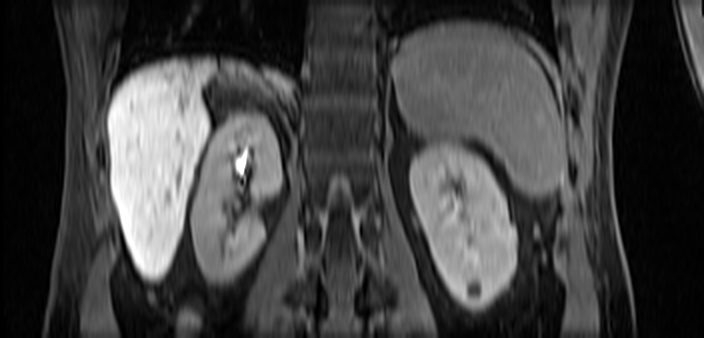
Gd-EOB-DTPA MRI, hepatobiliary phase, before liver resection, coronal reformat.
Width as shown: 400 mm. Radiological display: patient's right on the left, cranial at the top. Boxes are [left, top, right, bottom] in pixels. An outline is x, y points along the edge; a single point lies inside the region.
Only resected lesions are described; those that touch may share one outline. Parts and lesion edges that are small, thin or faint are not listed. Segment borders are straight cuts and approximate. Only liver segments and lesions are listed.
Segment VI (right posterior section, inferior): outline 108,116 207,116 209,135 193,170 193,188 187,191 183,236 177,239 179,246 164,279 143,279 128,252 122,223 110,194. Segment VII (right posterior section, superior) is seen at outline 163,58 234,58 235,61 217,62 215,77 205,78 199,85 199,104 205,107 207,115 108,115 110,101 122,80 135,69 146,69 149,63 160,63.